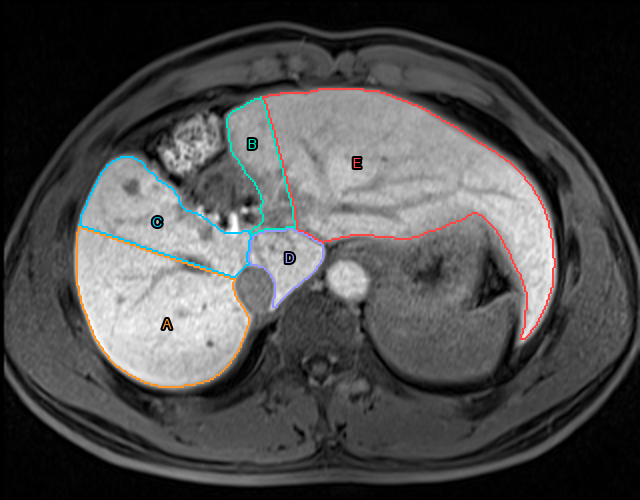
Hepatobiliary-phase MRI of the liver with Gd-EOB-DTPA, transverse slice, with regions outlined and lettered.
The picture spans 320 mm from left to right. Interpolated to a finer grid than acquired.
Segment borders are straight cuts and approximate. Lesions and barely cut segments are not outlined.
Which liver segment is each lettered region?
A: S7
B: S4
C: S8
D: S1
E: S2